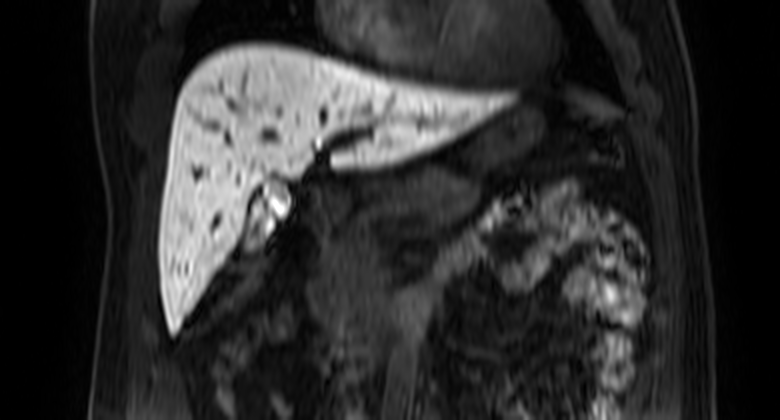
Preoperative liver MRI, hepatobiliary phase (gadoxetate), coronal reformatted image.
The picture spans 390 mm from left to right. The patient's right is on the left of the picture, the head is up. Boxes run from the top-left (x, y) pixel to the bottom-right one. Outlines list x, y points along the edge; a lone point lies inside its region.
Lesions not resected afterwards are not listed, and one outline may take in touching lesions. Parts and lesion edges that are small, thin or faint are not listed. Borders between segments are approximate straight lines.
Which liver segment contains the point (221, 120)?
Segment 8.
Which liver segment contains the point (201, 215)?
Segment 5.
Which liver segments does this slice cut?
Segments 2, 3, 4, 5 and 8.